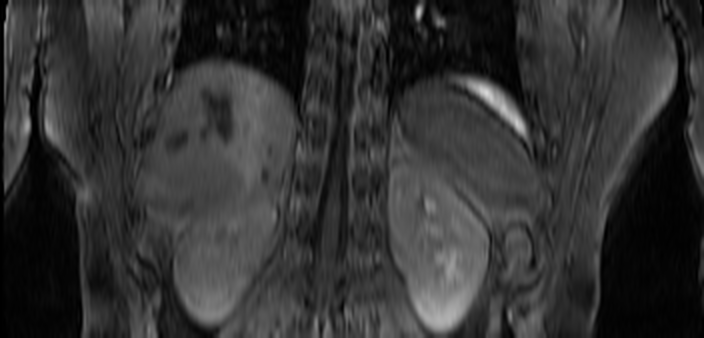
Hepatobiliary-phase MRI of the liver with Gd-EOB-DTPA, coronal reformatted image.
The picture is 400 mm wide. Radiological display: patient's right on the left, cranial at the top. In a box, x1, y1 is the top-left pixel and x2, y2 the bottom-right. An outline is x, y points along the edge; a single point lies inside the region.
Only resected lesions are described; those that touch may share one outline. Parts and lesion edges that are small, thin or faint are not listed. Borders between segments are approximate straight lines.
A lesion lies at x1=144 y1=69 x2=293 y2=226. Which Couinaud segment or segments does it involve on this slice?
Segments 6 and 7.
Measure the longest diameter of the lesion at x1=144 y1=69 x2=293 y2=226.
About 105 mm.
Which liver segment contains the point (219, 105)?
Segment 7.
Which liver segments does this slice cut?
Segments 2, 6 and 7.